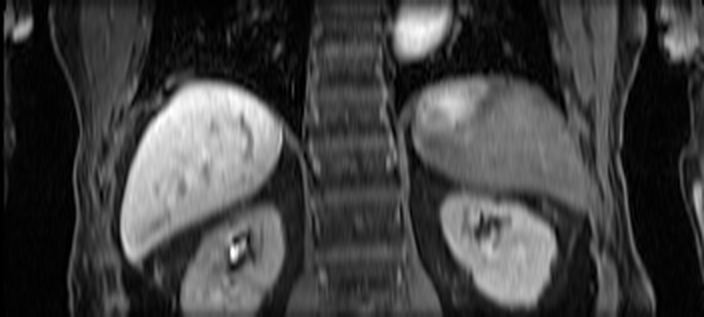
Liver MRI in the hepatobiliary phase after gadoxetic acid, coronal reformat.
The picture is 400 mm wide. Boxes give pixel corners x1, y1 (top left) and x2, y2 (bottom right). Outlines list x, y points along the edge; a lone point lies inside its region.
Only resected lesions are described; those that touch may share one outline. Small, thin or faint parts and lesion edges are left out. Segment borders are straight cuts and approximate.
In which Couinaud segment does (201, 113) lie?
Segment 7.
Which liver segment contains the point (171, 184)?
Segment 6.
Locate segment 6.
Outline 142,143 279,143 279,151 269,172 251,194 243,194 240,200 231,200 228,205 211,210 200,221 189,221 179,231 171,231 168,237 155,242 133,263 122,241 120,223 130,170.
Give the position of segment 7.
Outline 186,85 233,85 235,90 252,95 281,128 281,141 142,142 152,122.
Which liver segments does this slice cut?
Segments 6 and 7.